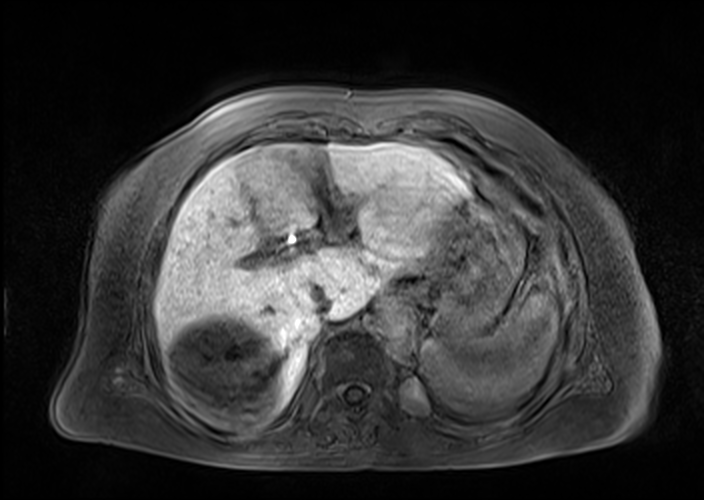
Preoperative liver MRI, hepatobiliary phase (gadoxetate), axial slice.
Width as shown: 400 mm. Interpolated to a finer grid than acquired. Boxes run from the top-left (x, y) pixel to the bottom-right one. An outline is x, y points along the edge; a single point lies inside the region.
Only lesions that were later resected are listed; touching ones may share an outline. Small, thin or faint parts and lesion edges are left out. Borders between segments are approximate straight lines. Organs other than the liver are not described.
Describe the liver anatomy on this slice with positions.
Segment I: (349, 277). Segment III lies at (407, 193). Segment IV lies at (271, 182). Segment VII lies at (237, 370). Segment VIII is seen at (217, 259). The liver lesion lies at (166, 316) to (281, 429), in segment VII, longest diameter 70 mm here, hypointense relative to the liver.